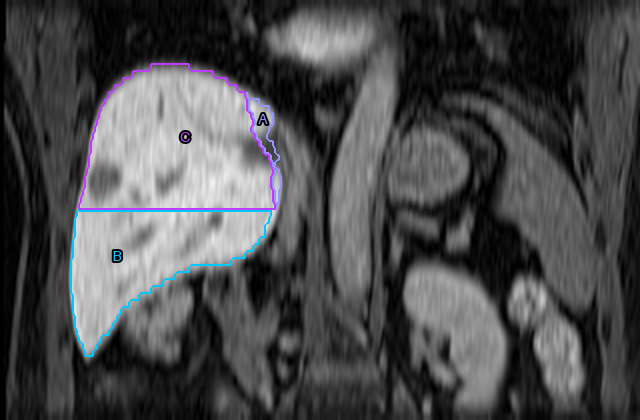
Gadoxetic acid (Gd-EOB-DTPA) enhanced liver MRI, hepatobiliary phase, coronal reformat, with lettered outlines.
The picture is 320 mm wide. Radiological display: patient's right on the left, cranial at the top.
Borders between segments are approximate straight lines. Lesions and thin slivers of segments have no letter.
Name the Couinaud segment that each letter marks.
A: segment VII
B: segment V
C: segment VIII